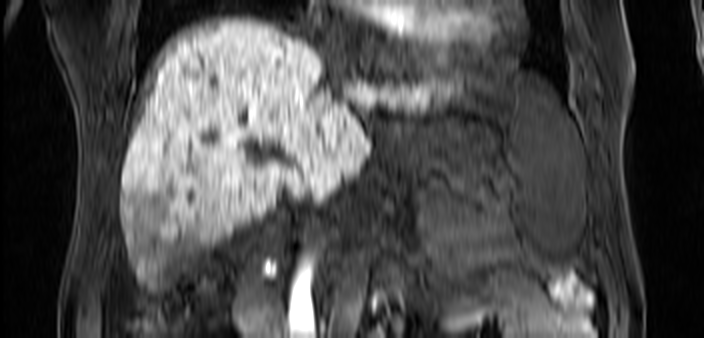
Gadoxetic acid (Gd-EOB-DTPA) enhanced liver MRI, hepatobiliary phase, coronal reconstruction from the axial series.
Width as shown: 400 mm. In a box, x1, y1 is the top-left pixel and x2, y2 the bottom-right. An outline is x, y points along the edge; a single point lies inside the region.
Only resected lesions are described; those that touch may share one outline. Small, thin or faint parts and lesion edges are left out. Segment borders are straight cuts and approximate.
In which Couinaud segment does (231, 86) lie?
Couinaud segment VIII.
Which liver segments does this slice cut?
Couinaud segments I, II, V, VI and VIII.
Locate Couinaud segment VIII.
x1=126 y1=26 x2=321 y2=147.
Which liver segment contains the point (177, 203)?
Couinaud segment V.
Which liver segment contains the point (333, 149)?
Couinaud segment I.